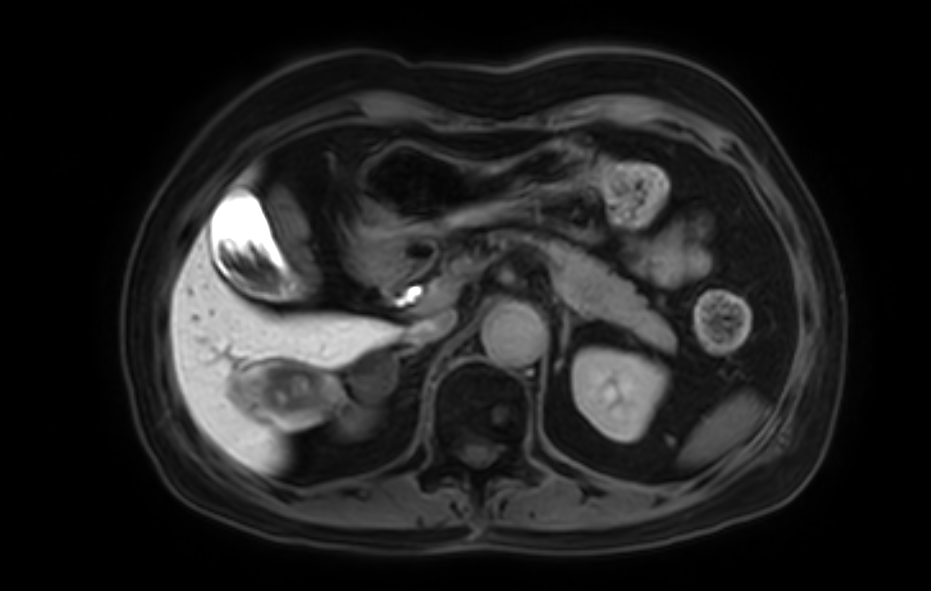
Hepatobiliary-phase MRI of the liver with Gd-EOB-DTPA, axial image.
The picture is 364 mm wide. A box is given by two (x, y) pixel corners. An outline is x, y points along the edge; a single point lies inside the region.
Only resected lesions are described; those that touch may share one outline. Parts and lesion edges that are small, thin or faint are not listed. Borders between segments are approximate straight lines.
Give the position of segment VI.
Outline (400, 337) (398, 343) (377, 347) (336, 370) (347, 387) (345, 406) (312, 428) (286, 433) (291, 458) (274, 475) (235, 459) (196, 420) (184, 399) (184, 388).
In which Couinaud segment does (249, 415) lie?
Segment VI.
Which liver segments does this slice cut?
Segments V and VI.
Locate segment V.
Outline (199, 231) (208, 233) (207, 258) (214, 274) (244, 301) (271, 314) (352, 314) (382, 320) (403, 336) (183, 388) (172, 346) (172, 304).
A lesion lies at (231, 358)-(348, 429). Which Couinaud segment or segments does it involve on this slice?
Segment VI.
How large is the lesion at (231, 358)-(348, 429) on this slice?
About 47 mm.
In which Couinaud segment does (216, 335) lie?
Segment V.